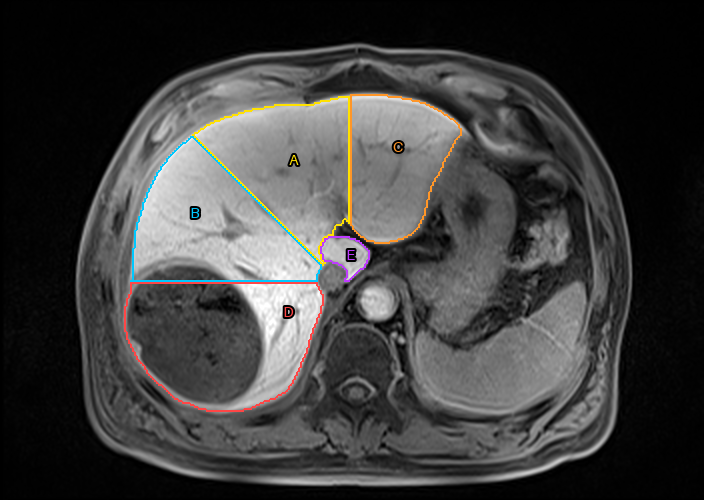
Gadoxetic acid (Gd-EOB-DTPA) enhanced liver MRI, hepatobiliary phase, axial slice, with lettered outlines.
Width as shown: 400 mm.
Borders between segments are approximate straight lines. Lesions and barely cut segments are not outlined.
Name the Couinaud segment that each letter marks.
A: segment IV
B: segment VIII
C: segment II
D: segment VII
E: segment I